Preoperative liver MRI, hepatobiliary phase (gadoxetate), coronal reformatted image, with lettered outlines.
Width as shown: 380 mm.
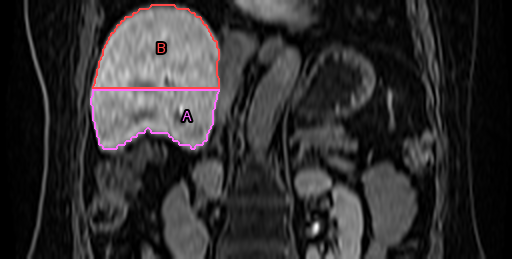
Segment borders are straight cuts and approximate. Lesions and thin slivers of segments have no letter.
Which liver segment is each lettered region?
A: segment V
B: segment VIII